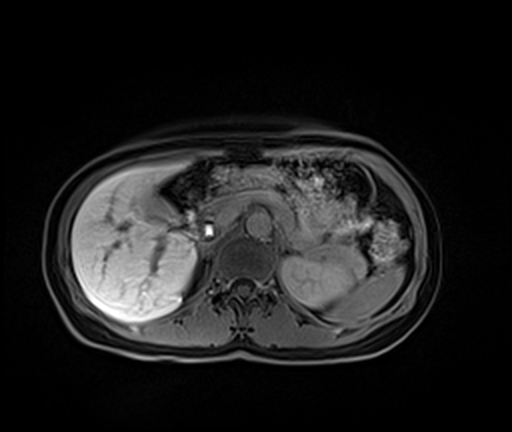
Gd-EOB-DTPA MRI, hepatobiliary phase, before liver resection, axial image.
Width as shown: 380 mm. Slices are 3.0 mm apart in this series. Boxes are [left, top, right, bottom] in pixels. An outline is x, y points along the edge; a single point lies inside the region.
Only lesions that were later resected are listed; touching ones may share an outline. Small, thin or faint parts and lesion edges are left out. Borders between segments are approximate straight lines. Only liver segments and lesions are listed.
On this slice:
- Segment IV (left medial section): outline 172,164 179,164 181,167 171,175 164,177 159,183 156,183 147,195 144,195 124,173 136,168 155,168 156,166 171,166
- Segment V (right anterior section, inferior): outline 116,174 125,174 145,196 143,209 152,222 163,226 166,232 185,236 193,247 74,251 72,230 82,204 96,186
- Segment VI (right posterior section, inferior): outline 186,248 195,250 195,263 187,283 179,292 179,303 167,313 139,321 120,319 92,303 76,275 72,257 72,250 89,252